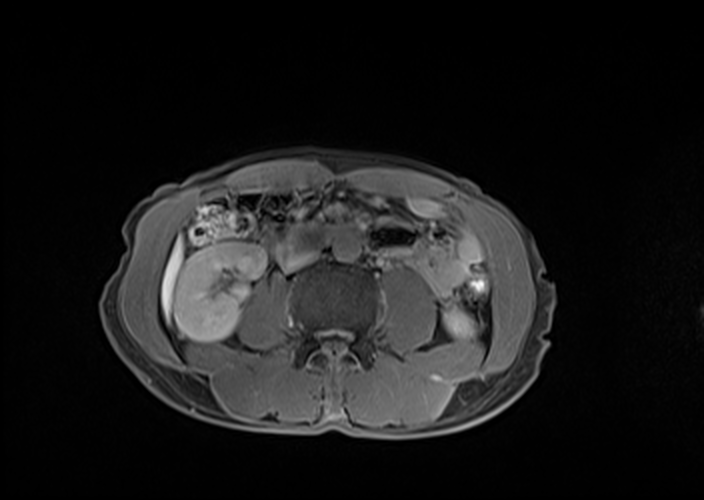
Liver MRI in the hepatobiliary phase after gadoxetic acid, axial image.
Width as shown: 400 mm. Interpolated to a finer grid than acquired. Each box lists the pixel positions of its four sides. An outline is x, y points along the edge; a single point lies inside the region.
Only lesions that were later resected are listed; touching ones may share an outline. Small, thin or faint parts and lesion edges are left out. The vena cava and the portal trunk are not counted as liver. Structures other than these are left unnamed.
The liver lies at outline (176, 246) (179, 246) (179, 249) (181, 250) (181, 259) (179, 260) (179, 265) (177, 266) (175, 277) (173, 278) (173, 285) (171, 286) (171, 293) (169, 294) (169, 305) (166, 309) (164, 307) (164, 300) (162, 299) (162, 288) (164, 287) (166, 270) (168, 269) (170, 258) (172, 257). Right paraspinal musculature: left=216, top=360, right=331, bottom=423. The left paraspinal musculature lies at left=344, top=358, right=449, bottom=427.
No lesion that was later resected is cut by this slice.